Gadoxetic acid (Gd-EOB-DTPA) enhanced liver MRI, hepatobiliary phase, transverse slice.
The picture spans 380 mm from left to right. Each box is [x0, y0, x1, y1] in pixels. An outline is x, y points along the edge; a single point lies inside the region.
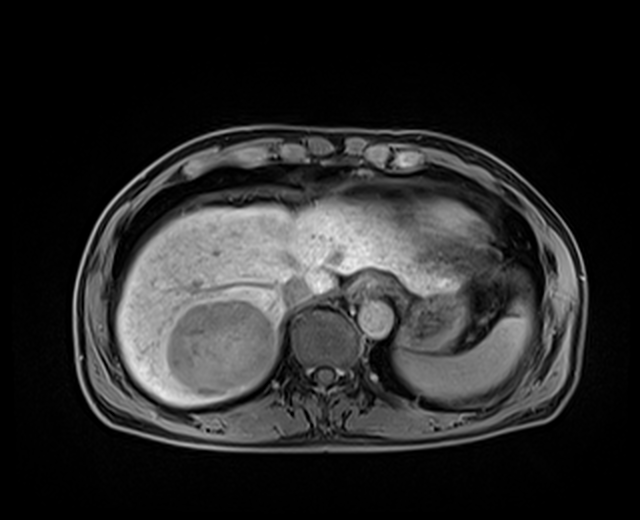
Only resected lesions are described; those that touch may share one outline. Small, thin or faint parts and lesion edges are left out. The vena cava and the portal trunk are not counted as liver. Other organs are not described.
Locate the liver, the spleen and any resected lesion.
The liver lies at outline 320,202 399,224 429,244 450,272 463,274 461,285 455,291 420,295 387,269 328,269 337,285 314,293 304,272 296,271 275,288 285,306 277,326 277,355 251,391 213,403 170,405 130,377 116,339 116,314 138,254 160,230 212,208 277,204 295,218. Spleen: outline 508,318 525,318 529,324 527,345 505,373 475,393 446,397 428,391 406,379 394,363 400,354 461,356 475,352 480,344 488,341 502,320. The liver lesion occupies outline 210,300 249,300 271,320 277,330 279,344 273,365 257,385 240,387 221,399 202,399 182,387 170,375 166,361 168,340 178,320 188,310, 69 mm across on this slice, darker than the surrounding parenchyma.